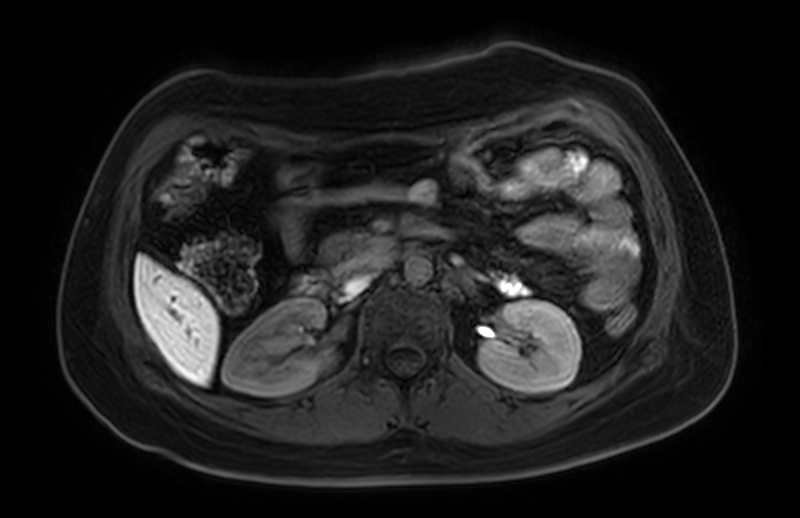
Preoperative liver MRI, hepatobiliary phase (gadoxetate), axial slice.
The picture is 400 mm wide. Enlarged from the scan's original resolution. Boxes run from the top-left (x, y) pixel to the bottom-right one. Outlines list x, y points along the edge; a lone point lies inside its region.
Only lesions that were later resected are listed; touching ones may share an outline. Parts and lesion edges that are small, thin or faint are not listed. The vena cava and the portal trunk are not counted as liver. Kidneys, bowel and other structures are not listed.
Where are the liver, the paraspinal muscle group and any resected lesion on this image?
Liver: (134, 256) to (217, 383). The right paraspinal muscle group lies at (242, 386) to (399, 441). The left paraspinal muscle group is seen at (414, 380) to (571, 443).
No resected lesion lies on this slice.